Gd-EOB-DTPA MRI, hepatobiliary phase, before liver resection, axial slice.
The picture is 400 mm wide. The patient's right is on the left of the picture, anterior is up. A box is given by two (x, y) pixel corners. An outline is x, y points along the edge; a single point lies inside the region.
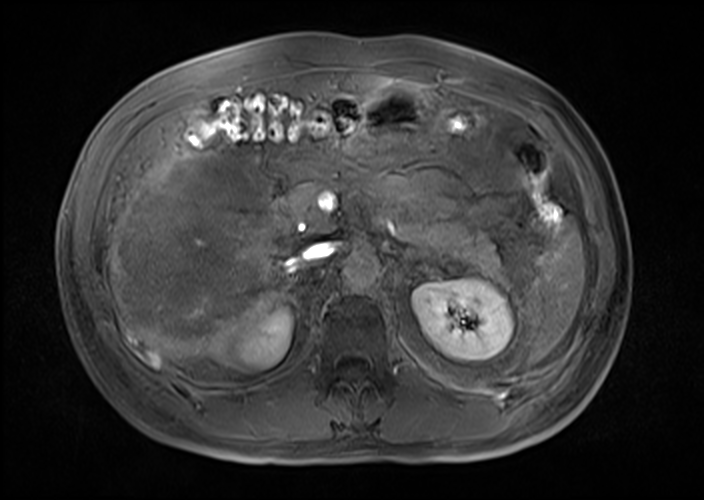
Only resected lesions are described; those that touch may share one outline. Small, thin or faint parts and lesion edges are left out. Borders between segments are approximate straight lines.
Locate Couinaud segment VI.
Outline (220, 328) (221, 331) (219, 332) (217, 339) (205, 351) (202, 351) (197, 355) (190, 355) (189, 357) (174, 357) (182, 350) (189, 348) (192, 344) (199, 342) (202, 338) (213, 334).
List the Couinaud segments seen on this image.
Couinaud segments V and VI.
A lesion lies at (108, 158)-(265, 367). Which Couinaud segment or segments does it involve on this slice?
Couinaud segment V.
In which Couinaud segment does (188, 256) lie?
Couinaud segment V.